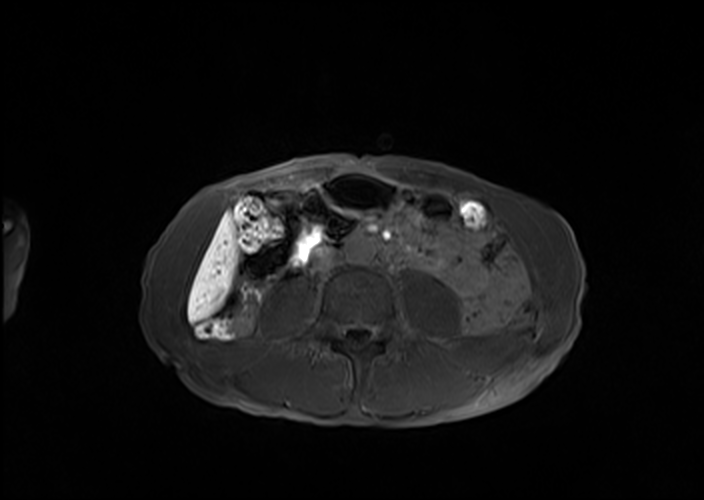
Gd-EOB-DTPA MRI, hepatobiliary phase, before liver resection, axial image.
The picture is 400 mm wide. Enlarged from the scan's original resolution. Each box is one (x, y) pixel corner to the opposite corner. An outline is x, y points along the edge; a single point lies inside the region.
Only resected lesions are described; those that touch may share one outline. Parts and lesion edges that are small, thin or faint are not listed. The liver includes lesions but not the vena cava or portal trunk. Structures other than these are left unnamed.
The liver is seen at outline 224,214 229,214 231,222 231,279 219,305 192,321 188,315 190,292 200,262. The right paraspinal muscle group is seen at (320, 390). The left paraspinal muscle group occupies outline 412,342 429,346 457,364 463,370 462,374 473,378 477,385 471,395 443,407 414,409 403,415 374,415 364,411 362,398 370,387 372,374 386,366 405,368.